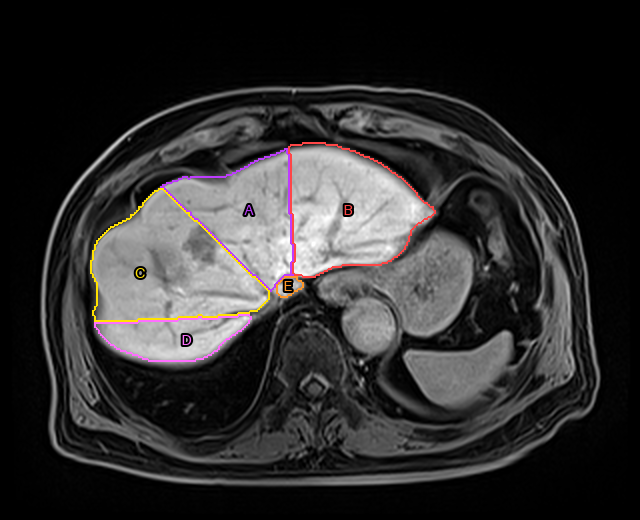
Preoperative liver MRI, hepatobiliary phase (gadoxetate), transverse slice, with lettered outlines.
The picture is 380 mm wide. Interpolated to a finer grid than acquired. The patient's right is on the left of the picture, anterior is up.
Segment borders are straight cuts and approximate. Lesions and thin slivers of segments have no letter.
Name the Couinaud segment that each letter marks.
A: Couinaud segment IV
B: Couinaud segment II
C: Couinaud segment VIII
D: Couinaud segment VII
E: Couinaud segment I